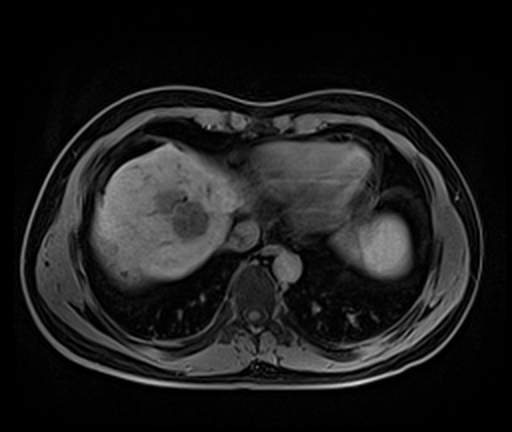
Hepatobiliary-phase MRI of the liver with Gd-EOB-DTPA, transverse slice.
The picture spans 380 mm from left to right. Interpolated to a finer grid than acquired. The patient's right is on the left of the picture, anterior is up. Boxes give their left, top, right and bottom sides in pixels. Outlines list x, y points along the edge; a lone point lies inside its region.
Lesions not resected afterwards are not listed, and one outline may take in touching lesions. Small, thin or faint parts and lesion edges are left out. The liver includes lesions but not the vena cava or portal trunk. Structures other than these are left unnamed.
Liver: left=92, top=148, right=243, bottom=281 and left=334, top=216, right=411, bottom=277. The lesion is seen at left=156, top=190, right=209, bottom=237, 47 mm across on this slice, hypointense to the surrounding liver.